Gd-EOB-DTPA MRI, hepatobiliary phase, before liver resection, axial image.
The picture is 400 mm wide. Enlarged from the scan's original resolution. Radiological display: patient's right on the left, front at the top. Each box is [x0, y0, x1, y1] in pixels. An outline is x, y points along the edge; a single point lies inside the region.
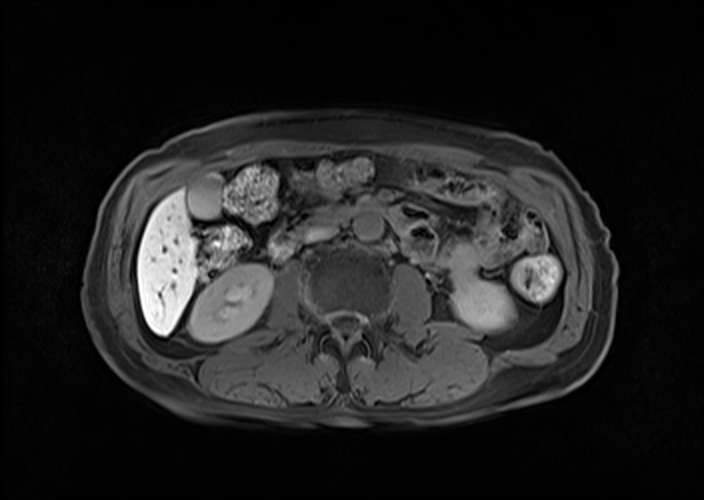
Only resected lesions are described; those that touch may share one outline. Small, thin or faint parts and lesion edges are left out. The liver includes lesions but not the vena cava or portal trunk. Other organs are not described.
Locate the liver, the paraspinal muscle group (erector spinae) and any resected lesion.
The liver occupies [138, 186, 197, 335]. The right paraspinal muscle group (erector spinae) is seen at [198, 346, 331, 403]. The left paraspinal muscle group (erector spinae) is seen at [348, 346, 481, 405].